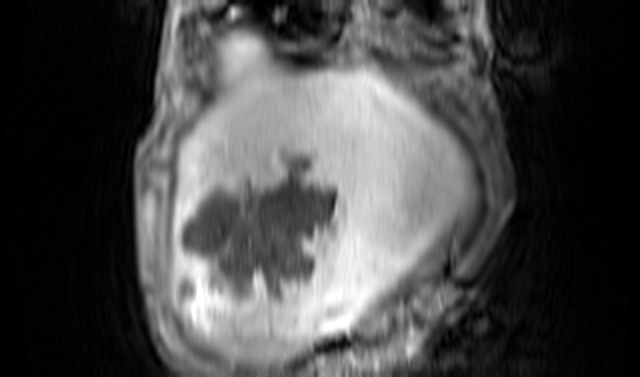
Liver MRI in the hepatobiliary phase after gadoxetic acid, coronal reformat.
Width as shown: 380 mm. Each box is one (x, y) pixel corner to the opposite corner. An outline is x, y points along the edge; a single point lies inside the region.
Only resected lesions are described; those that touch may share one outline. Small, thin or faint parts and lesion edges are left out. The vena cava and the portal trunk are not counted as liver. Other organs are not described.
The liver lies at box (166, 65) to (477, 364) and point (240, 49). The liver lesion occupies outline 187,271 191,272 197,290 195,298 189,299 187,301 187,305 193,307 192,311 189,311 188,306 183,305 182,301 176,298 176,296 180,293 180,284 178,278 184,277 and box (178, 147) to (339, 305) and outline 209,306 214,306 215,307 217,316 213,319 212,323 205,323 204,319 208,316 208,307, longest diameter 102 mm here (largest piece), hypointense relative to the liver.